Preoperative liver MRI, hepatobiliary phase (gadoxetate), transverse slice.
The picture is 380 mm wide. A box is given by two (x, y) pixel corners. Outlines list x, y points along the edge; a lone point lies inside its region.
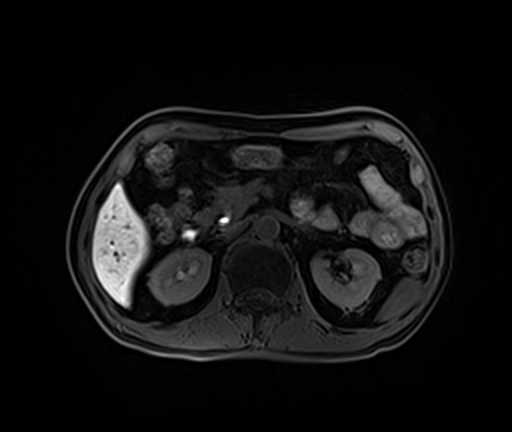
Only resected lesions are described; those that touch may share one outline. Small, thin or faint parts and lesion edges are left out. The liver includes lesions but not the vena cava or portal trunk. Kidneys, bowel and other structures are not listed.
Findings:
- Liver: outline (118, 184) (125, 194) (127, 203) (145, 228) (145, 255) (131, 276) (127, 305) (118, 303) (106, 291) (98, 279) (92, 259) (98, 214) (110, 192)
- Spleen: outline (406, 278) (417, 280) (421, 284) (421, 293) (417, 301) (407, 311) (378, 323) (376, 314) (394, 293) (396, 286)
- Right paraspinal musculature: outline (220, 308) (227, 308) (236, 316) (251, 314) (251, 331) (241, 334) (243, 345) (237, 347) (170, 347) (146, 335) (148, 330) (187, 330) (188, 326) (205, 318) (208, 314) (217, 312)
- Left paraspinal musculature: outline (272, 314) (279, 314) (284, 320) (289, 320) (292, 316) (307, 316) (326, 334) (371, 334) (371, 339) (361, 347) (349, 351) (294, 351) (289, 347) (270, 347) (260, 335) (260, 320)
This slice passes through no resected lesion.